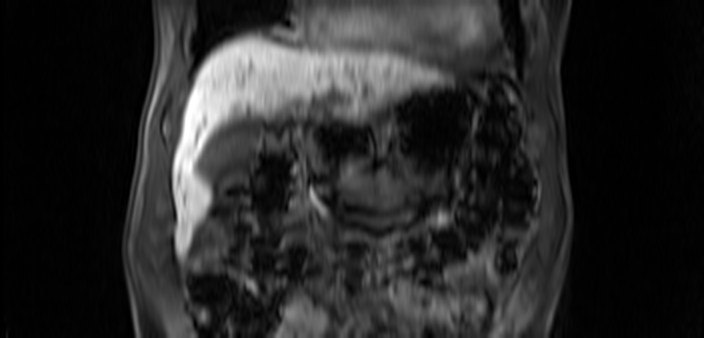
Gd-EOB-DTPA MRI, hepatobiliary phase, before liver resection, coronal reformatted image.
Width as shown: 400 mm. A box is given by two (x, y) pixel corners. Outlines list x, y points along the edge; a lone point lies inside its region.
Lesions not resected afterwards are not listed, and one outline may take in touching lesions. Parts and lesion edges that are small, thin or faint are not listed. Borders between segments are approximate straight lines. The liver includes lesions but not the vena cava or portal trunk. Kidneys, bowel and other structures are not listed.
The liver lies at outline (247, 26) (264, 26) (297, 48) (357, 48) (404, 58) (445, 83) (379, 99) (372, 110) (333, 110) (334, 101) (346, 96) (327, 89) (316, 99) (263, 110) (263, 120) (227, 120) (211, 133) (195, 165) (213, 194) (207, 220) (195, 228) (183, 258) (174, 241) (178, 223) (172, 199) (182, 101) (190, 98) (188, 85) (206, 54).
No resected lesion lies on this slice.